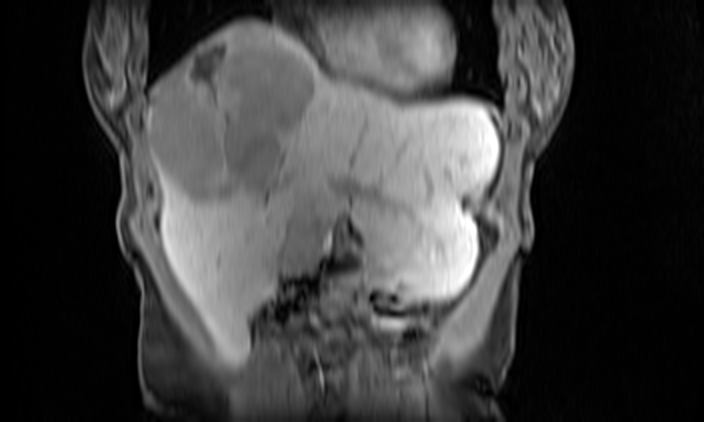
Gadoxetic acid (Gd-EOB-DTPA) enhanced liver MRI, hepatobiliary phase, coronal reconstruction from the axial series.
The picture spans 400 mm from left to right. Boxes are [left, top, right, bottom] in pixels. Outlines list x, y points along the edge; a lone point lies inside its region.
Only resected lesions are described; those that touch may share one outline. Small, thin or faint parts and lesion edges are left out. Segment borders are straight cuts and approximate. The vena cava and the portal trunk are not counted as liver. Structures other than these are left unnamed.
Liver: outline 235,16 304,42 328,84 360,84 413,106 455,95 487,106 499,156 495,177 461,196 479,246 456,300 401,300 350,210 315,215 295,205 277,238 275,294 247,317 243,357 229,363 220,352 162,246 162,186 142,112 156,80. The focal liver lesion occupies outline 235,16 276,26 271,35 284,37 284,47 313,59 319,77 311,125 287,149 295,156 281,199 185,210 154,167 160,159 144,112 154,109 152,96 166,75 195,47 218,42, in segment VIII, 117 mm across on this slice, hypointense relative to the liver.